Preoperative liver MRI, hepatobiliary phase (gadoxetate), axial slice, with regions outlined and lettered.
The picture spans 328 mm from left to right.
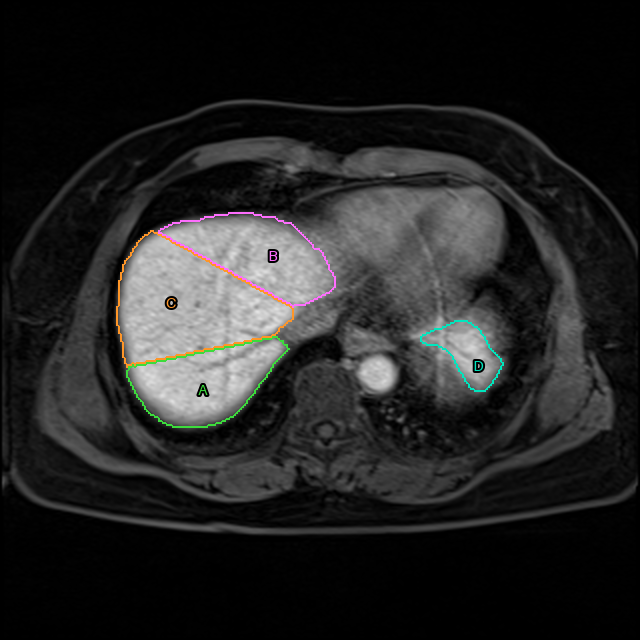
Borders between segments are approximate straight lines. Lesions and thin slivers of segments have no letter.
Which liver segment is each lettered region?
A: S7
B: S4
C: S8
D: S2